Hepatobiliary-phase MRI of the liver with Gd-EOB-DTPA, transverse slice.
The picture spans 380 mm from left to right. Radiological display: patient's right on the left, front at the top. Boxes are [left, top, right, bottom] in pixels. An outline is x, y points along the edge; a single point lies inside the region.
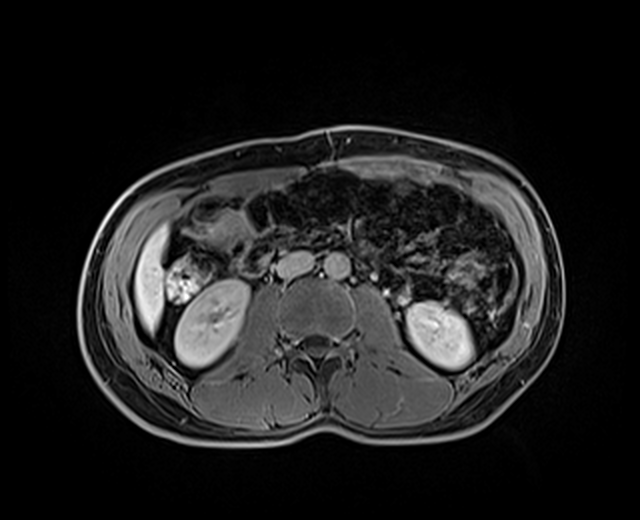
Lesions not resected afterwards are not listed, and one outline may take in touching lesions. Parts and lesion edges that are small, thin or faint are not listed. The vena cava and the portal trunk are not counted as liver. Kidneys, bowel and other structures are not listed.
{"liver": "outline 160,226 167,228 167,243 159,256 161,267 165,270 165,275 163,276 163,297 165,298 165,303 163,304 163,315 161,316 159,327 155,333 150,333 140,323 140,318 136,311 134,282 136,281 136,266 140,263 142,252 150,236", "right paraspinal muscle group (erector spinae)": "outline 276,366 284,374 303,374 311,382 317,405 303,421 269,427 228,425 200,413 192,401 196,386 225,386 255,378", "left paraspinal muscle group (erector spinae)": "outline 358,362 367,362 372,368 398,376 447,380 451,386 449,401 437,413 417,421 368,423 354,419 332,405 330,376 340,368 353,368"}
No resected lesion lies on this slice.